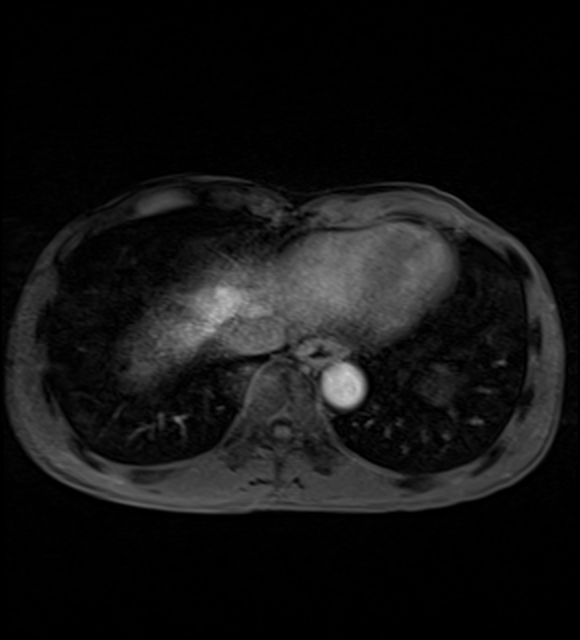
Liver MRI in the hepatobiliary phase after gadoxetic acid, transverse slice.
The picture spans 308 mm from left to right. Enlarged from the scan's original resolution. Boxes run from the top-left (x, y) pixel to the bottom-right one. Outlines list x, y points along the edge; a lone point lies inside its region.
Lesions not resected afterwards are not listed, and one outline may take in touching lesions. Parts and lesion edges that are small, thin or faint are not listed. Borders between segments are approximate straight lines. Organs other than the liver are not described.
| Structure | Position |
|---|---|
| S4 | (211, 306) |
| S8 | (177, 337) |